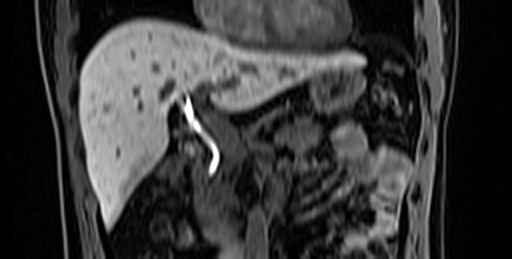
Liver MRI in the hepatobiliary phase after gadoxetic acid, coronal reformat.
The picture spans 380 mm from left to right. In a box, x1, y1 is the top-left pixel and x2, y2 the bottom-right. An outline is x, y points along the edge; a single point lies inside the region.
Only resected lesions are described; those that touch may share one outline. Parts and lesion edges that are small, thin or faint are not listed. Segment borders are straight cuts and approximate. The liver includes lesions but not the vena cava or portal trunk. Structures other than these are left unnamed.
Liver: outline 139,16 184,24 192,32 208,32 235,49 359,53 365,63 362,68 311,72 241,112 216,104 210,95 216,84 199,84 186,96 179,96 167,106 167,144 159,160 107,226 88,172 80,124 80,74 84,61 107,32.
No resected lesion lies on this slice.